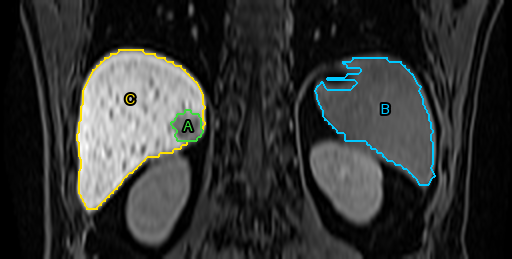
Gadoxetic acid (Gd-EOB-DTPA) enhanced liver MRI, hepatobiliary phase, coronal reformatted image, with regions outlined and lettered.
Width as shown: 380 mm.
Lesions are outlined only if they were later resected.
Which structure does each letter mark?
A: focal liver lesion (later resected)
B: spleen
C: liver